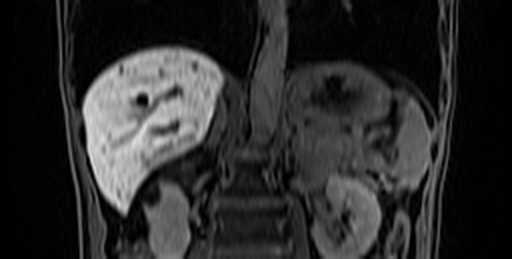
Hepatobiliary-phase MRI of the liver with Gd-EOB-DTPA, coronal reformatted image.
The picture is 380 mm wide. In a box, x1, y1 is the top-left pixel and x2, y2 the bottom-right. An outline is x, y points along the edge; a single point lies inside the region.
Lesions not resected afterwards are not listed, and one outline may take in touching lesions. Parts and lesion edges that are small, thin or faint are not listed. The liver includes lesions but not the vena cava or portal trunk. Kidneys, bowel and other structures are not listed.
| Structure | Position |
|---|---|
| liver | outline 150,45 183,45 185,49 207,53 209,59 219,65 217,75 221,91 213,106 209,128 199,144 180,145 172,153 157,157 155,164 143,171 129,209 120,213 108,205 94,176 94,163 88,156 84,124 86,94 102,69 108,69 120,57 136,53 138,49 148,49 |
| spleen | outline 407,97 417,102 417,108 421,110 423,120 427,122 429,156 419,171 423,176 417,179 418,185 414,181 410,185 403,185 396,172 400,152 398,134 408,104 |
No lesion that was later resected is cut by this slice.